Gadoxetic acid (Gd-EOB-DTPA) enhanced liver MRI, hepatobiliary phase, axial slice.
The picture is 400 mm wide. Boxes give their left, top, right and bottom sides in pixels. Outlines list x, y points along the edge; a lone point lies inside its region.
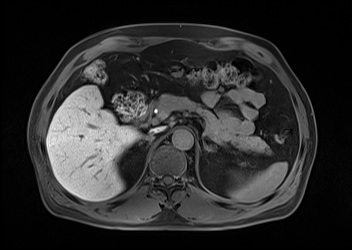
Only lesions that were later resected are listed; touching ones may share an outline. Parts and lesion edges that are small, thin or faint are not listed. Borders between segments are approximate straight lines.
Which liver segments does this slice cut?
Segments V and VI.
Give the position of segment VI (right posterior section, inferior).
Outline (46, 143) (129, 143) (129, 146) (119, 154) (115, 160) (115, 171) (122, 182) (122, 190) (107, 200) (99, 201) (88, 201) (73, 195) (54, 176).
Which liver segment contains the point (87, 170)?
Segment VI (right posterior section, inferior).